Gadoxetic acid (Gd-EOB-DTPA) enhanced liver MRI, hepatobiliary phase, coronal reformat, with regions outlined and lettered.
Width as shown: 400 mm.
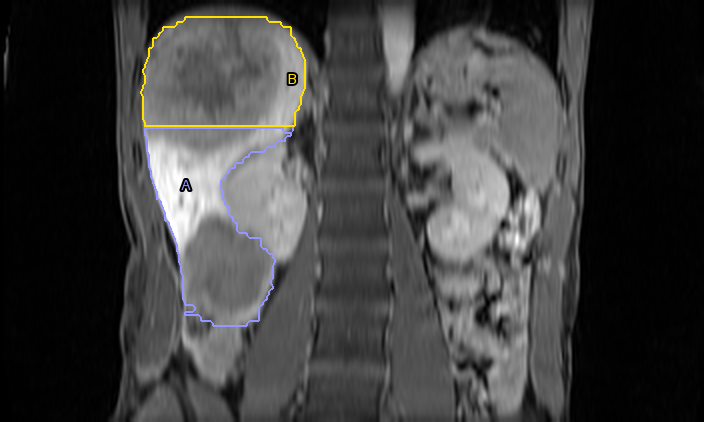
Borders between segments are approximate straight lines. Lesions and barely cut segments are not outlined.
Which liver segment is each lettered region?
A: segment 6
B: segment 7